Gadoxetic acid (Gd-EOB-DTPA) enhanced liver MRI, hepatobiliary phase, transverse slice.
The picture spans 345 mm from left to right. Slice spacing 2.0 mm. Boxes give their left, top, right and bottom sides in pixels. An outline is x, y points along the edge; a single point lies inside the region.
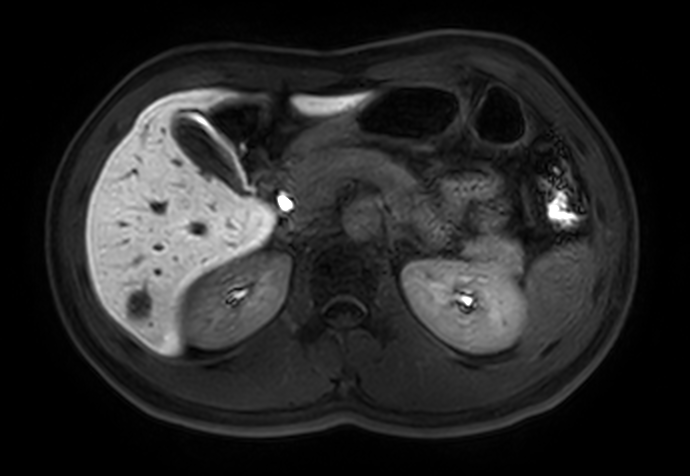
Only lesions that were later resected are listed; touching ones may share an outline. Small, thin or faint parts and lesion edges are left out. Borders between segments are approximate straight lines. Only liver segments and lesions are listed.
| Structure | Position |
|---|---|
| segment III | outline (352, 94) (361, 94) (363, 99) (331, 113) (306, 113) (298, 109) (294, 103) (296, 96) (351, 96) |
| segment IV | outline (196, 90) (219, 90) (225, 94) (225, 97) (205, 107) (196, 107) (195, 105) (176, 107) (176, 104) (170, 99) (170, 96) (174, 94) (195, 92) |
| segment V | outline (168, 96) (177, 108) (169, 124) (177, 147) (202, 176) (215, 178) (238, 196) (265, 206) (273, 218) (267, 233) (86, 229) (90, 198) (110, 154) (130, 133) (138, 116) |
| segment VI | outline (86, 230) (267, 235) (257, 245) (208, 267) (183, 288) (175, 312) (179, 347) (175, 353) (160, 353) (122, 325) (100, 301) (88, 265) |
| liver lesion | left=128, top=288, right=151, bottom=319; lying in segment VI; longest diameter 16 mm here; hypointense relative to the liver |